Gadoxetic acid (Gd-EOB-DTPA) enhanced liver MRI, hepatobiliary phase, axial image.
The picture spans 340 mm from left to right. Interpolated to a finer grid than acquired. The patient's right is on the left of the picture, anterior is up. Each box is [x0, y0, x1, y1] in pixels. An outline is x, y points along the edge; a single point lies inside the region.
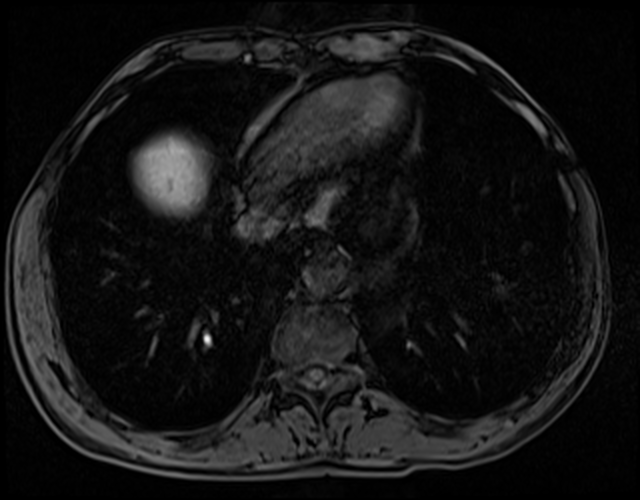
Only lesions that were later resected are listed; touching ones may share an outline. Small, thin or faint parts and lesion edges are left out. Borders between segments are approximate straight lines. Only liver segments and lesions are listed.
On this slice:
- Segment IV: outline 168,136 185,140 199,152 203,170 203,191 199,197 140,159 144,148
- Segment VIII: outline 138,158 193,194 197,198 195,205 181,213 164,211 156,207 138,185 136,179
No lesion that was later resected is cut by this slice.